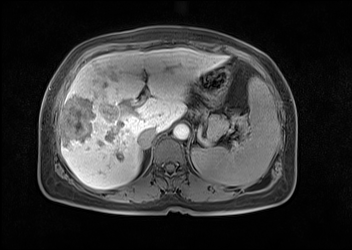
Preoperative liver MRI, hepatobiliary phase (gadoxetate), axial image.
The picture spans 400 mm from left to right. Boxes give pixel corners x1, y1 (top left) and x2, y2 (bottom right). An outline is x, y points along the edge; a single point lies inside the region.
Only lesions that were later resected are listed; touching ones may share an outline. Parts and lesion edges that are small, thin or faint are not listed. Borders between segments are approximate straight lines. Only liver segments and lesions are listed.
{"segment I": "(158, 113)", "segment III": "(174, 70)", "segment IV": "(123, 69)", "segment V": "(89, 114)", "segment VI": "(106, 165)", "liver lesion 1": "outline 93,62 100,63 106,71 113,66 120,77 115,81 109,77 106,101 94,103 96,122 91,134 83,142 74,139 64,147 61,141 61,121 65,103 75,94 91,97; lying in segment V, extending into segment IV; longest diameter 108 mm here", "liver lesion 2": "x1=105 y1=122 x2=132 y2=147; lying in segment V with extension into segment VI; 32 mm across on this slice"}